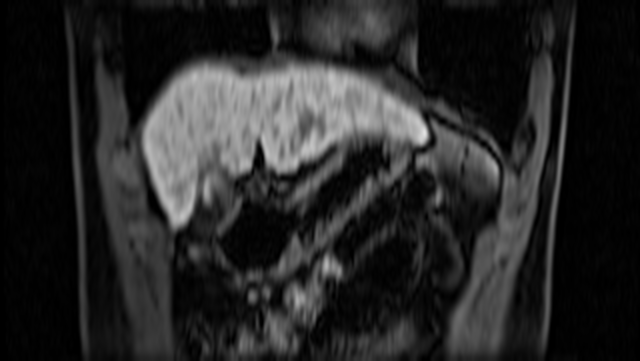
Hepatobiliary-phase MRI of the liver with Gd-EOB-DTPA, coronal reformat.
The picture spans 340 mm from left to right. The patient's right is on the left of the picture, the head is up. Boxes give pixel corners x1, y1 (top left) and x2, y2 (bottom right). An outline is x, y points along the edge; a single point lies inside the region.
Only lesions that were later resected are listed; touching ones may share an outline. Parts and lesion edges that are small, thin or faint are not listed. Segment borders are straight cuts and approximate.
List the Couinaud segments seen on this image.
Couinaud segments II, III, IV, V and VIII.
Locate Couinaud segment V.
Outline 145,129 170,129 171,131 175,218 179,220 178,225 172,224 168,210 160,201 152,179 148,167 148,159 144,150.
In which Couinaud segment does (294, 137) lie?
Couinaud segment III.
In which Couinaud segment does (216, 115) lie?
Couinaud segment IV.